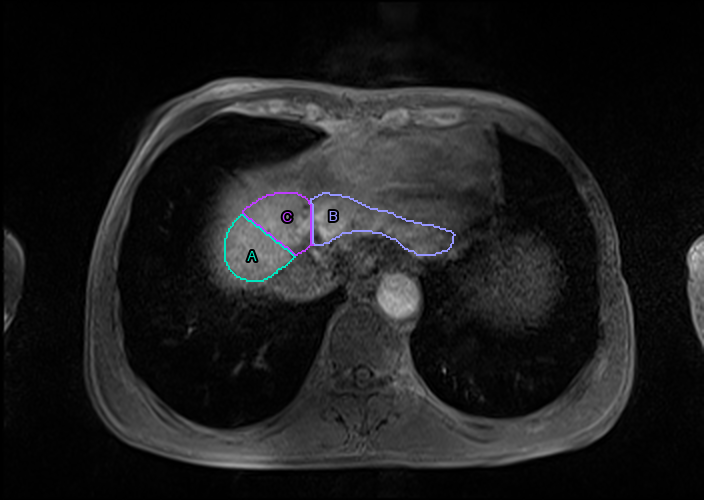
Hepatobiliary-phase MRI of the liver with Gd-EOB-DTPA, axial image, with regions outlined and lettered.
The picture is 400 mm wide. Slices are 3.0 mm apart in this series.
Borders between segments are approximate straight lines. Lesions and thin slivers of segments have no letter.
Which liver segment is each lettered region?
A: segment 8
B: segment 2
C: segment 4